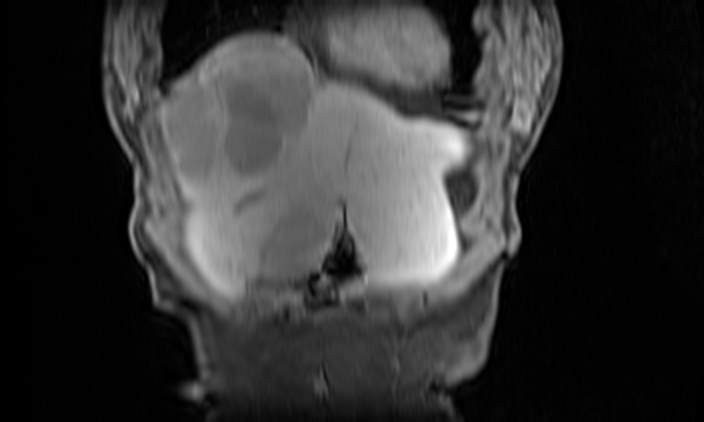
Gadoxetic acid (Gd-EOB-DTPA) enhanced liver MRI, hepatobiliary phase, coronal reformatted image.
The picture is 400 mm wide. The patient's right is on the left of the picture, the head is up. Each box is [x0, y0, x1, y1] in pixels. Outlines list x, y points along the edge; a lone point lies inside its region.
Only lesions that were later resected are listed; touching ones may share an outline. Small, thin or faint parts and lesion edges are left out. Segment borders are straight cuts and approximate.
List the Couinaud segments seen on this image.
S2, S3, S4, S5 and S8.
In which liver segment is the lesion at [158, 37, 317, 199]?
S8.
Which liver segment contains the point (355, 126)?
S4.
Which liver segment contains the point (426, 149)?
S2.